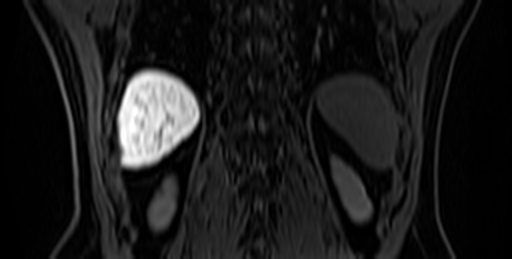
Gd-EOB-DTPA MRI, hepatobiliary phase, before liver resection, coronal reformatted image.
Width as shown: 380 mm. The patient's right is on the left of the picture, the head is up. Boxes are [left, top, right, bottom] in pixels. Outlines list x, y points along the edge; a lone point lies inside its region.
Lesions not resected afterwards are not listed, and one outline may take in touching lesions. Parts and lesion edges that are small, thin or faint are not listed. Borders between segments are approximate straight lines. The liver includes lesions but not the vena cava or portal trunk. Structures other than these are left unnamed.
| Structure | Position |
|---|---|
| liver | outline 146,69 153,69 155,73 166,73 180,81 189,90 195,102 197,120 191,132 182,137 176,145 172,145 166,153 162,153 156,161 151,161 148,165 125,165 122,160 118,118 132,78 144,73 |
| spleen | outline 337,81 370,81 377,86 387,108 393,110 395,116 391,120 395,140 384,165 371,165 368,161 363,161 350,142 332,124 328,124 320,108 320,98 324,90 |
No lesion that was later resected is cut by this slice.